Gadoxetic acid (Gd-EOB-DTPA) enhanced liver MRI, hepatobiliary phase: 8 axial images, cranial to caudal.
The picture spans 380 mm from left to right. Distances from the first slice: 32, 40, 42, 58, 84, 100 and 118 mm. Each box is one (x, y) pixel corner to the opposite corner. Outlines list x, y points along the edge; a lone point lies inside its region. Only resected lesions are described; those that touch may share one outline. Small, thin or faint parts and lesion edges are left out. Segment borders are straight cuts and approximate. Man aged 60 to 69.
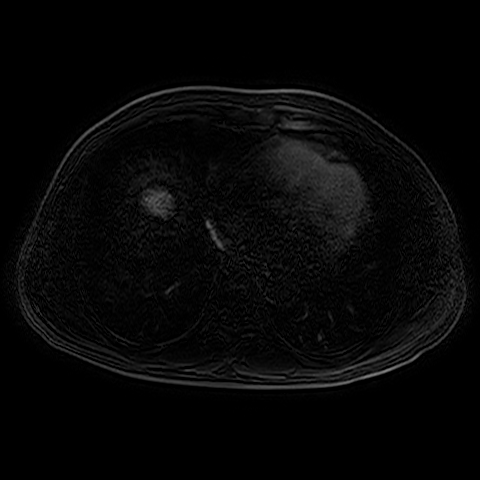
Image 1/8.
Shows segment VIII.
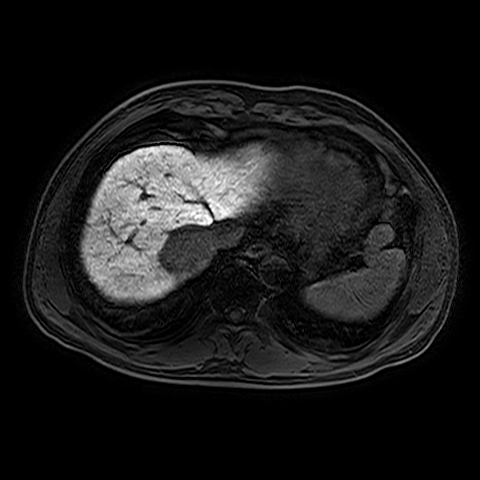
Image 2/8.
Shows segments II, IV, VII and VIII. Liver lesion at (157, 226) to (216, 273), lying in segment VII, longest diameter 51 mm here, darker than the surrounding parenchyma.
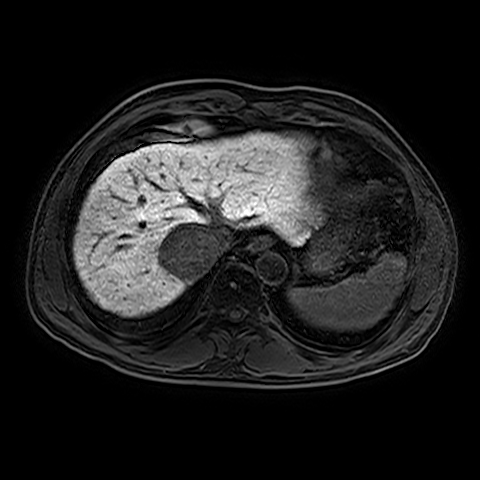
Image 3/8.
Shows segments II, IV, VII and VIII. Liver lesion at (159, 224) to (224, 280), in segment VII, extending into segment VIII, measuring 55 mm on this slice, hypointense relative to the liver.
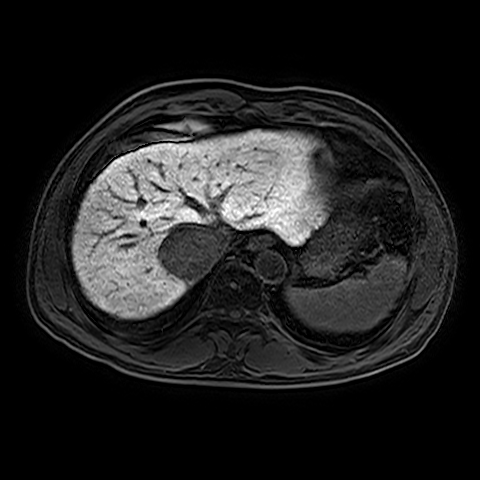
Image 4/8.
Shows segments II, IV, VII and VIII. Liver lesion at (158, 224) to (226, 280), lying in segment VII, extending into segment VIII, measuring 57 mm on this slice, darker than the surrounding parenchyma.
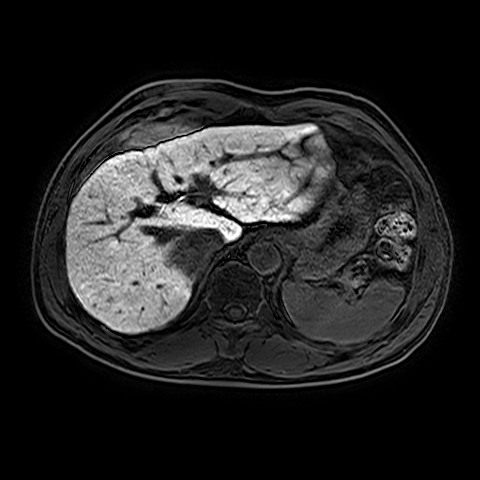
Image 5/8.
Shows segments I, III, IV, VII and VIII. Liver lesion at (168, 239) to (209, 278), located in segment VII, measuring 35 mm on this slice, hypointense relative to the liver.
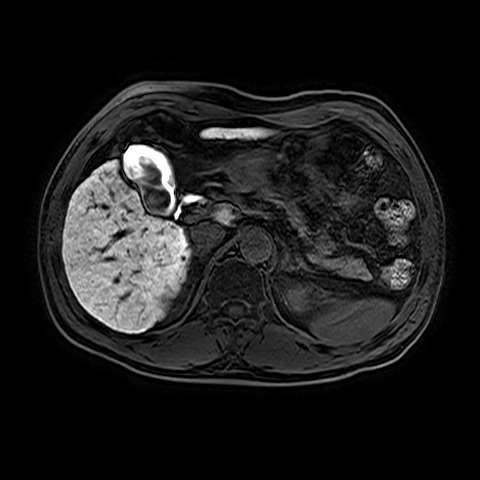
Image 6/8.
Shows segments III, V and VI.
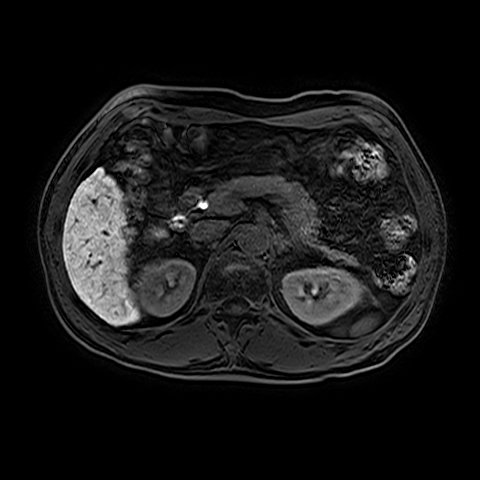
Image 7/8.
Shows segments V and VI.
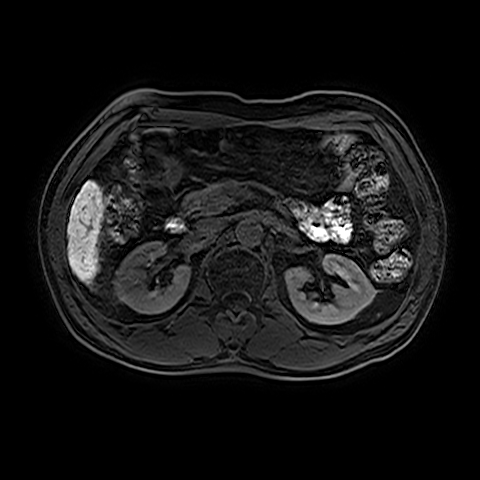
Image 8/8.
Shows the liver.
Impression: liver lesion in segment VII, up to 57 mm across; later resected. Pathology after resection: hepatocellular carcinoma. Pathology of the surrounding liver: hepatitis.